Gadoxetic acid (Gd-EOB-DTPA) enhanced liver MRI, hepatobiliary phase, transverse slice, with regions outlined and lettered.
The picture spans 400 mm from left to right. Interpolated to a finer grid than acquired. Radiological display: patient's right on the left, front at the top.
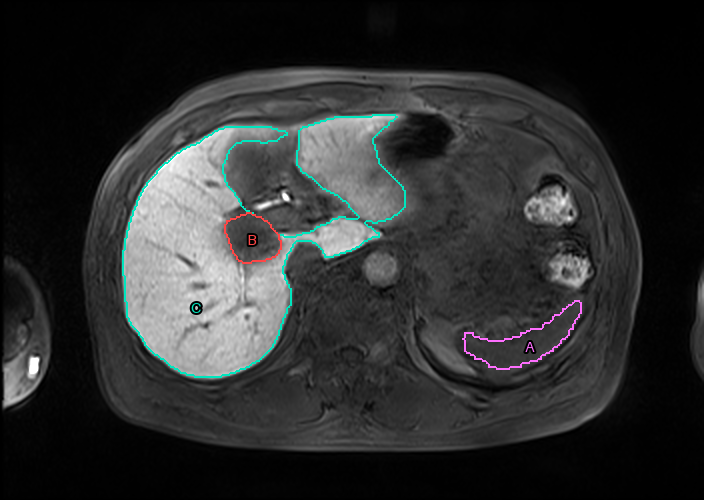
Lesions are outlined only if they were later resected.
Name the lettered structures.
A: spleen
B: lesion (later resected)
C: liver